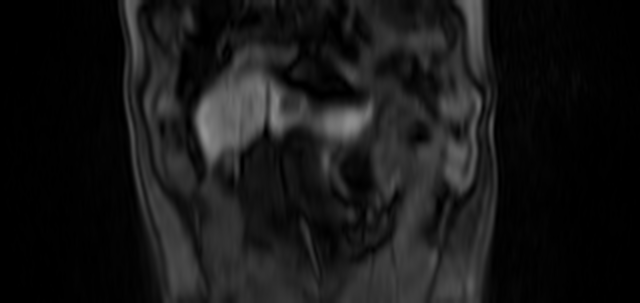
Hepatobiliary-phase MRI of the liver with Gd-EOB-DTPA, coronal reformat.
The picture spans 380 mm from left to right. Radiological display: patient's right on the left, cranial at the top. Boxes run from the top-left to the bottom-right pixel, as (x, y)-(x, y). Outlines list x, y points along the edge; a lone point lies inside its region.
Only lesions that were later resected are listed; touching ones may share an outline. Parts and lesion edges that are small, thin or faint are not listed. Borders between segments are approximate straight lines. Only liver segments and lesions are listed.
Segment III (left lateral section, inferior) lies at outline (271, 91) (281, 96) (302, 96) (305, 109) (313, 116) (323, 111) (344, 111) (348, 106) (351, 111) (362, 111) (363, 119) (347, 135) (322, 135) (302, 120) (276, 135) (268, 119) (266, 97). Segment IV (left medial section) occupies (198, 71)-(277, 145). The focal liver lesion lies at (278, 96)-(303, 120), lying in segment III, longest diameter 17 mm here, hypointense to the surrounding liver.